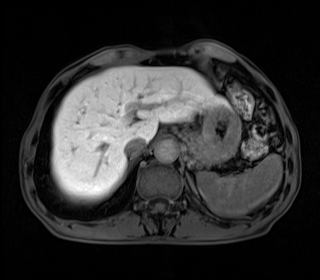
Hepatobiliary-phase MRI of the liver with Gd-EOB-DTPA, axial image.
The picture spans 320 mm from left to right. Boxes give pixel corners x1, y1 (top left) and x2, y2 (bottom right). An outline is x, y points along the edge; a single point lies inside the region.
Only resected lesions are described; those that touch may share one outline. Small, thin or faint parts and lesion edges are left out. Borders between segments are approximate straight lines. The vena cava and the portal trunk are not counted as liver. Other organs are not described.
Findings:
- Liver: outline 131,66 190,68 228,102 232,110 216,105 196,113 187,121 159,121 147,143 137,137 125,144 123,152 127,165 111,189 95,198 73,196 60,186 53,170 53,127 59,109 70,91 82,81 111,68
- Spleen: outline 269,156 276,156 278,159 279,176 276,184 252,205 238,211 226,212 215,208 208,202 200,188 198,174 203,171 213,173 218,179 229,182 238,176 251,173